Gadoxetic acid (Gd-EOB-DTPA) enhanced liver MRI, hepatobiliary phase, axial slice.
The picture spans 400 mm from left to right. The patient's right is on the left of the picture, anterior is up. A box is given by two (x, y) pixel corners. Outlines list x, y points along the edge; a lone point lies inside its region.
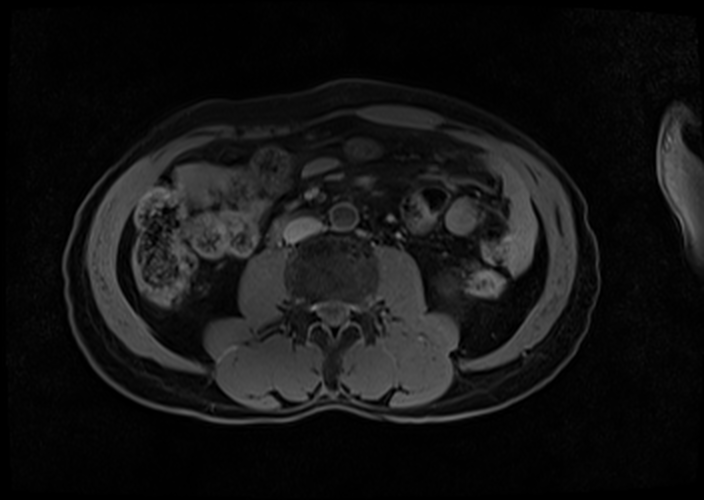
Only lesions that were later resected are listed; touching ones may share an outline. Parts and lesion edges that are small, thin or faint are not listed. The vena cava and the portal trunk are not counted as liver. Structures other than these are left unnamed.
The right paraspinal muscle group is seen at outline (272, 338) (287, 342) (292, 350) (309, 350) (319, 356) (315, 387) (297, 401) (272, 389) (265, 394) (269, 400) (265, 407) (252, 407) (232, 399) (216, 379) (218, 362) (234, 350) (261, 346). Left paraspinal muscle group: outline (390, 336) (417, 342) (443, 362) (447, 381) (433, 399) (409, 407) (392, 407) (390, 402) (394, 396) (400, 400) (406, 397) (393, 387) (383, 397) (372, 401) (340, 385) (342, 362) (352, 348) (359, 346) (371, 350).
No lesion that was later resected is cut by this slice.